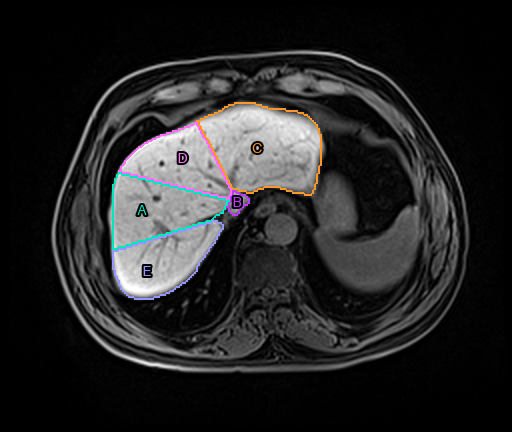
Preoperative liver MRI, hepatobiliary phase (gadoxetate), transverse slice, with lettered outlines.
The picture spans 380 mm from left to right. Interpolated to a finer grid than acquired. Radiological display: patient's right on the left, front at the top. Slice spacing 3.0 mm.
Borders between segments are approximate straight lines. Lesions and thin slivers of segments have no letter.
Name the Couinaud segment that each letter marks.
A: segment VIII
B: segment I
C: segment II
D: segment IV
E: segment VII